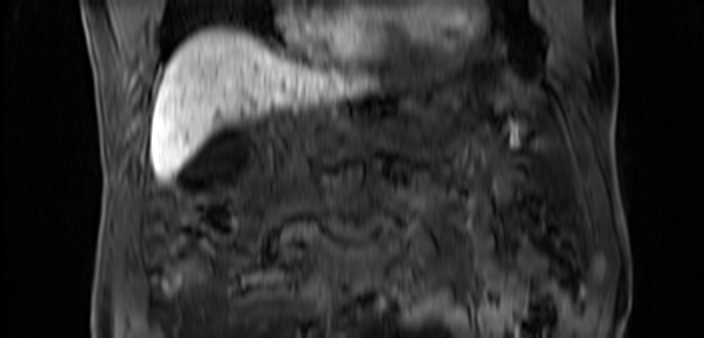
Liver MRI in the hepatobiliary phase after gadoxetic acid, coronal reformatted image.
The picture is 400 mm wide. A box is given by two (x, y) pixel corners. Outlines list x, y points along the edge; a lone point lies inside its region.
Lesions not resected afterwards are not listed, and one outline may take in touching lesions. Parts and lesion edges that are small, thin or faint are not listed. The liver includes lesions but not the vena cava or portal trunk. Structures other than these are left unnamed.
The liver occupies outline (219, 26) (223, 32) (254, 37) (275, 58) (298, 63) (301, 69) (358, 69) (361, 74) (370, 74) (375, 83) (362, 94) (327, 99) (324, 105) (281, 105) (266, 115) (255, 115) (253, 120) (229, 120) (226, 126) (215, 126) (183, 159) (180, 168) (168, 179) (159, 179) (152, 162) (152, 128) (168, 64) (197, 32) (216, 32).